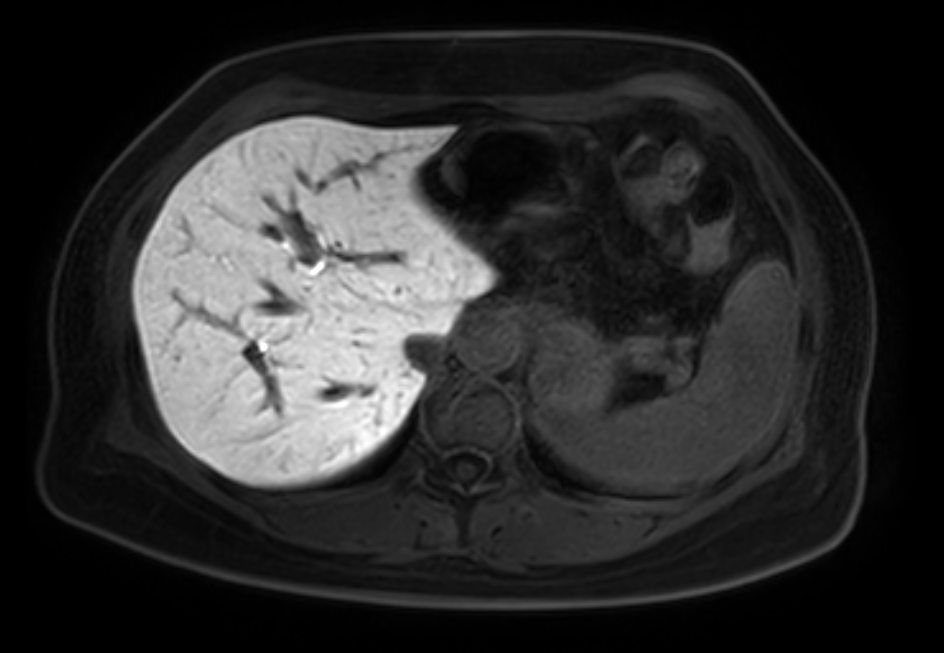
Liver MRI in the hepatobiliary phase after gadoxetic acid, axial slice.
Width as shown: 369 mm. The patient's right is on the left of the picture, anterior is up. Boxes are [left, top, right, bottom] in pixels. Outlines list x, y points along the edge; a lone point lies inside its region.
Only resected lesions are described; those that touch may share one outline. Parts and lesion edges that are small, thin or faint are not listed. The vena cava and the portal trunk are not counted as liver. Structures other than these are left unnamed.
Liver: outline 296,118 382,130 445,130 440,144 416,167 413,187 431,215 488,268 491,280 486,289 462,303 447,331 433,335 413,331 404,340 404,356 422,383 398,424 373,447 310,477 256,482 221,470 168,425 142,344 134,280 154,225 184,176 234,137. The spleen lies at outline 764,263 783,271 791,336 770,411 738,459 695,479 633,483 590,472 563,456 544,433 544,410 605,422 682,395 699,375 706,348 718,340 733,286. Right paraspinal muscle group: (376, 526). The left paraspinal muscle group lies at outline 543,495 573,511 606,518 649,518 654,525 620,553 598,557 523,558 499,555 491,542 482,547 473,544 468,523 482,504 506,501 522,513 533,509.